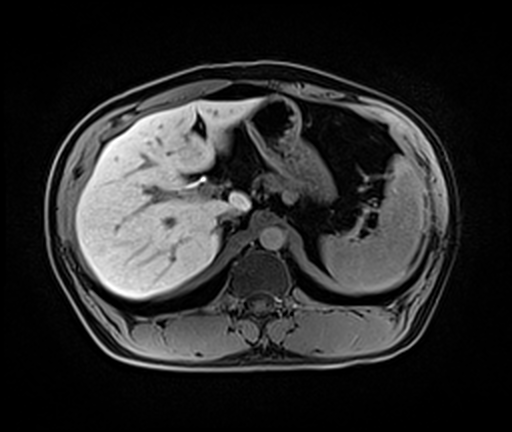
Gd-EOB-DTPA MRI, hepatobiliary phase, before liver resection, axial slice.
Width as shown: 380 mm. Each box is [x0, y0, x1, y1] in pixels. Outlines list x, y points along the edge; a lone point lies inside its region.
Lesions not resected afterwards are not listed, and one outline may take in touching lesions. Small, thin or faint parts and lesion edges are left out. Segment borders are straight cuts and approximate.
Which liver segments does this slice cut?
Couinaud segments I, III, IV, VII and VIII.
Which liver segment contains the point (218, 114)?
Couinaud segment III.
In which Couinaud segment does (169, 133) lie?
Couinaud segment IV.
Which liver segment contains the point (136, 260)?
Couinaud segment VII.